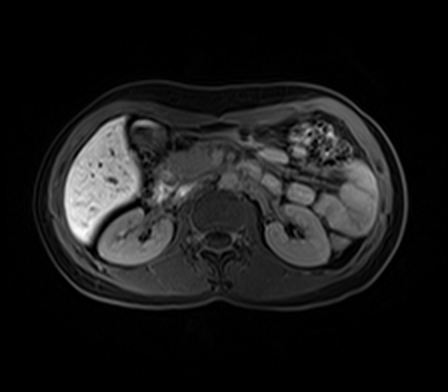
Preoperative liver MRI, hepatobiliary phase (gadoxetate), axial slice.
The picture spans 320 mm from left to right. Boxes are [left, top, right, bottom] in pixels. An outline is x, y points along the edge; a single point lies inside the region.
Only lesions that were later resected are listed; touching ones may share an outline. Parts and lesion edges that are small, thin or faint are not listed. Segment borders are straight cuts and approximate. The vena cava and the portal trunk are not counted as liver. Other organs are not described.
The liver lies at outline 118,118 123,120 125,147 137,170 137,187 127,201 112,207 97,222 87,241 82,241 68,223 64,205 66,180 74,160 92,136 104,124. The right paraspinal muscle group lies at outline 174,256 205,260 213,270 209,289 189,297 160,297 122,285 108,271 110,268 128,272 149,270 154,264 165,262. Left paraspinal muscle group: outline 258,252 262,256 277,260 280,266 292,272 327,276 329,279 283,299 252,299 232,287 234,284 226,275 226,264 232,260 245,262.